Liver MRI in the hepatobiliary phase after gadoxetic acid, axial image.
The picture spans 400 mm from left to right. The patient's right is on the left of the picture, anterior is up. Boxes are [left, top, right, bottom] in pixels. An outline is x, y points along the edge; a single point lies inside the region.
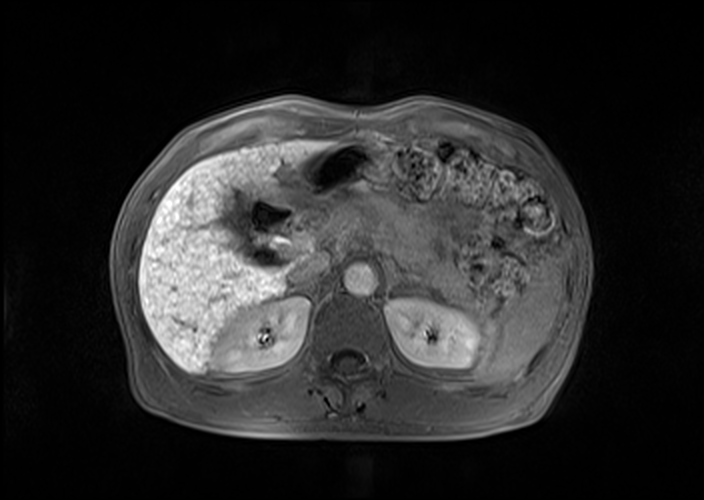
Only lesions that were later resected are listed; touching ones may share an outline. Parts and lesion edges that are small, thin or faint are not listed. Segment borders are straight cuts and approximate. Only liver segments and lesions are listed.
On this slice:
- Segment III: outline 294,140 335,142 337,145 330,145 323,151 320,149 319,151 312,153 309,157 306,157 301,163 298,163 297,165 290,165 282,159 282,156 280,155 280,146 286,142 293,142
- Segment IV: outline 260,146 279,146 281,156 273,172 273,187 265,193 232,189 220,203 186,173 208,158
- Segment V: outline 184,174 203,186 221,204 215,223 227,234 229,249 252,266 275,273 142,309 138,285 142,248 160,202
- Segment VI: outline 274,274 283,276 283,293 264,297 234,311 223,322 209,344 205,373 186,373 164,351 146,321 144,310
No resected lesion lies on this slice.